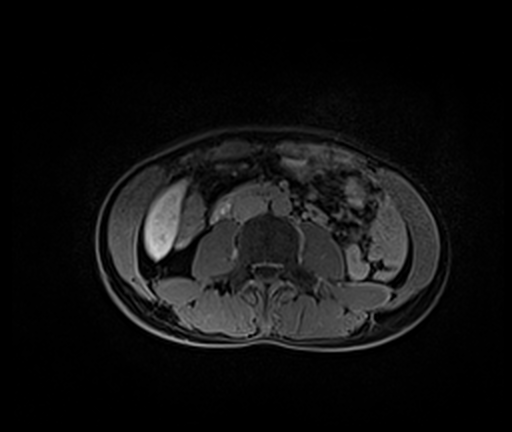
Gadoxetic acid (Gd-EOB-DTPA) enhanced liver MRI, hepatobiliary phase, axial slice.
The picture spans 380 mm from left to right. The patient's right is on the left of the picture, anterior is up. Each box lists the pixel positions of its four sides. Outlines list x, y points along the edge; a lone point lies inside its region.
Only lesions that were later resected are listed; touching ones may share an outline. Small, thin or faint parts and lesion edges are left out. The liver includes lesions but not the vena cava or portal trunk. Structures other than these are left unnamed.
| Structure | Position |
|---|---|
| liver | outline (176, 184) (183, 184) (183, 195) (179, 200) (175, 235) (169, 249) (161, 257) (154, 257) (146, 245) (148, 216) (154, 204) |
| right paraspinal muscle group | outline (212, 290) (218, 296) (237, 294) (255, 310) (255, 317) (251, 320) (255, 326) (255, 335) (251, 339) (228, 339) (225, 335) (212, 335) (193, 325) (188, 327) (174, 311) (176, 306) (184, 302) (191, 308) (198, 298) |
| left paraspinal muscle group | outline (292, 294) (295, 294) (296, 300) (302, 296) (311, 296) (318, 304) (322, 298) (339, 300) (348, 312) (365, 312) (365, 319) (351, 331) (337, 337) (286, 337) (280, 331) (278, 308) (284, 298) |
This slice passes through no resected lesion.